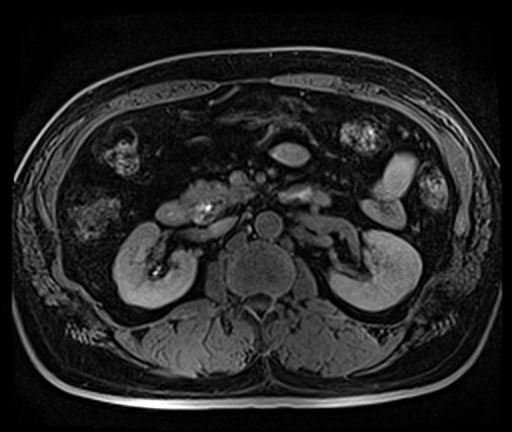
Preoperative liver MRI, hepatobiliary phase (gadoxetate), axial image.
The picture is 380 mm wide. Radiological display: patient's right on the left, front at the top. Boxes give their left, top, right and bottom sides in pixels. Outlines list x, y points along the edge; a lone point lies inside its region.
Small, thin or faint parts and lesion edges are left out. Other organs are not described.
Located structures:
- Right paraspinal musculature: outline (192, 320) (219, 320) (226, 338) (234, 331) (234, 322) (253, 328) (253, 349) (243, 356) (243, 367) (237, 373) (221, 369) (174, 371) (144, 357) (142, 346) (150, 332) (169, 326) (177, 338) (178, 324)
- Left paraspinal musculature: outline (304, 316) (327, 326) (334, 340) (342, 328) (363, 330) (377, 344) (379, 357) (363, 367) (337, 375) (324, 375) (303, 365) (297, 369) (286, 367) (280, 352) (272, 347) (270, 328) (278, 322) (287, 322) (287, 329) (297, 334)